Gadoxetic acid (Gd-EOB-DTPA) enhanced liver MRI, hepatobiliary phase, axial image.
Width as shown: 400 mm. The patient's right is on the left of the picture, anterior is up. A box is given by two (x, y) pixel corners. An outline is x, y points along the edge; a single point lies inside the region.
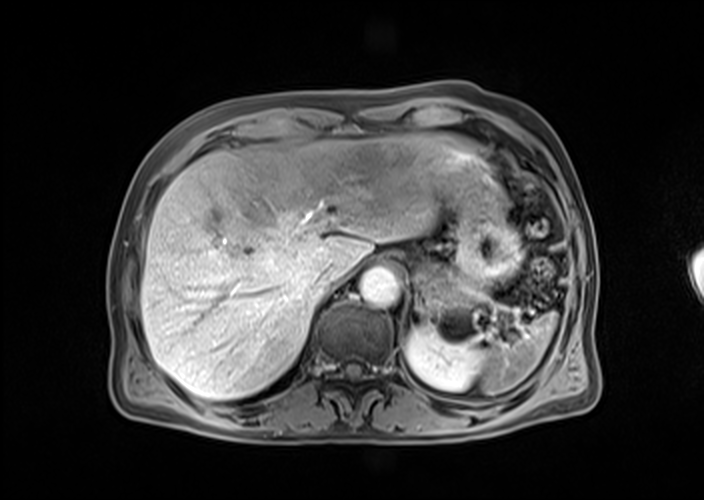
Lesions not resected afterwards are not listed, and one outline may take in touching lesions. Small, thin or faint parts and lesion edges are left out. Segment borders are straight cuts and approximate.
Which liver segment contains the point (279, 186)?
Segment 4.
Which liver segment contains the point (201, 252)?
Segment 8.
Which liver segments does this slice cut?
Segments 1, 2, 4, 7 and 8.
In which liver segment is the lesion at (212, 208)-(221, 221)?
Segment 8.
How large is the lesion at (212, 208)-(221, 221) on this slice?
About 8 mm.